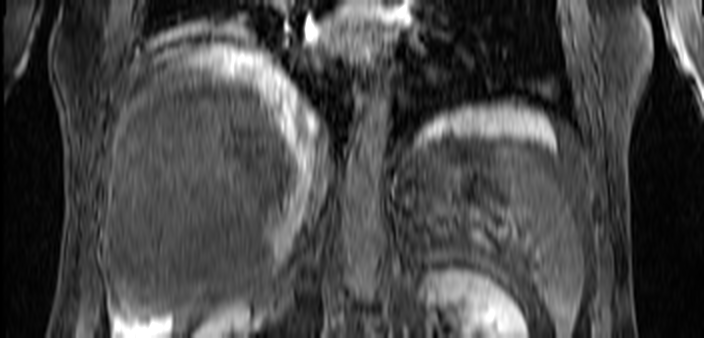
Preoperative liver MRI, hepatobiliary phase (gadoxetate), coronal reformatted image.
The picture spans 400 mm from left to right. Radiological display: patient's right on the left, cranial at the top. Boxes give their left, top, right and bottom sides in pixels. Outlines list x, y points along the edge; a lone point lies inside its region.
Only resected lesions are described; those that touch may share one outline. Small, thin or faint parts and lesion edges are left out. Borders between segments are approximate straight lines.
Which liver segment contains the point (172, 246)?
S5.
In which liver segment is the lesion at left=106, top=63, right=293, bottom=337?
S5 and S8.
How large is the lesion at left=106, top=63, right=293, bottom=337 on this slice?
About 169 mm.
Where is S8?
Outline (193, 42) (234, 42) (237, 48) (263, 48) (295, 85) (297, 179) (114, 179) (118, 107) (128, 106) (135, 90) (148, 88) (140, 80) (150, 79) (154, 70) (162, 67) (159, 53) (190, 48).
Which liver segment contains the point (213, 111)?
S8.
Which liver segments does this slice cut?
S2, S5, S6, S7 and S8.
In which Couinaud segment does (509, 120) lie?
S2.
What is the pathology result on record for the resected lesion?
Hepatocellular carcinoma.